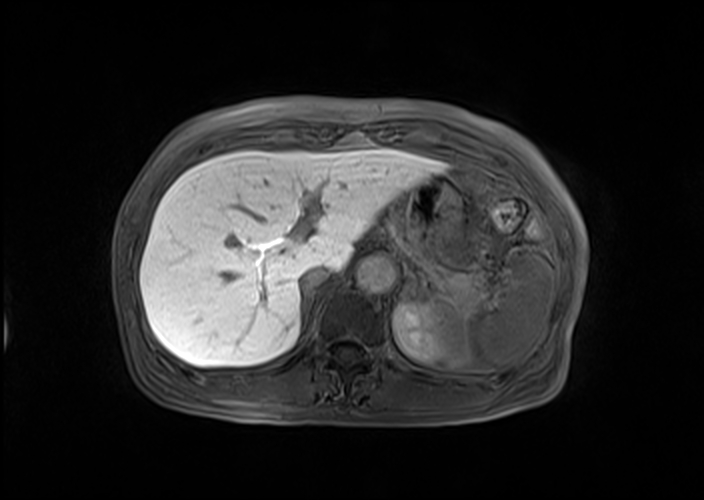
Hepatobiliary-phase MRI of the liver with Gd-EOB-DTPA, transverse slice.
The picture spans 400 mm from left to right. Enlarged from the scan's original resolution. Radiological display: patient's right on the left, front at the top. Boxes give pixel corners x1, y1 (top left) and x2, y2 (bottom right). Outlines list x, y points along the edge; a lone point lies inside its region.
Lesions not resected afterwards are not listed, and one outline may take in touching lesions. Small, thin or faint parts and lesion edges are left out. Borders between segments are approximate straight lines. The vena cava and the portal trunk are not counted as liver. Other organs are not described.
The liver occupies outline 250,150 308,156 324,152 395,150 435,160 445,169 380,205 363,235 351,242 355,251 343,269 326,271 312,267 301,274 299,331 289,349 276,355 275,359 247,365 196,365 166,347 150,327 142,293 146,238 162,198 182,174 210,160. The spleen lies at outline 526,256 543,258 549,270 551,301 541,331 537,332 533,343 513,359 503,363 488,361 478,345 480,322 502,305 514,283 514,266.